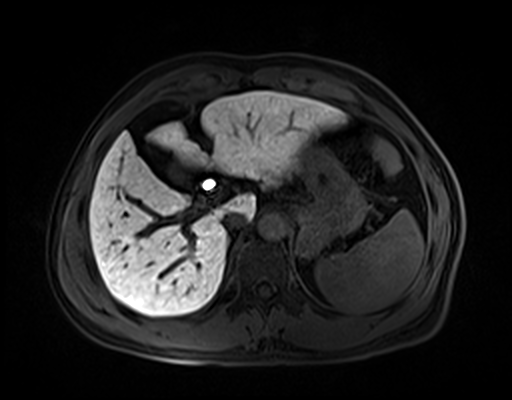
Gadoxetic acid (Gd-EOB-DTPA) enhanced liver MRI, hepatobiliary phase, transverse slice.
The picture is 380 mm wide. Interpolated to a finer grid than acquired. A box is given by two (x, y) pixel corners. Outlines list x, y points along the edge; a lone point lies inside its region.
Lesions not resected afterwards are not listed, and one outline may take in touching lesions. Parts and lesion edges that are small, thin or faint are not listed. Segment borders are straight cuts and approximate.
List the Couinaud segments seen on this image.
Segments I, III, IV, V and VI.
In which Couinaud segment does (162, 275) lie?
Segment VI.